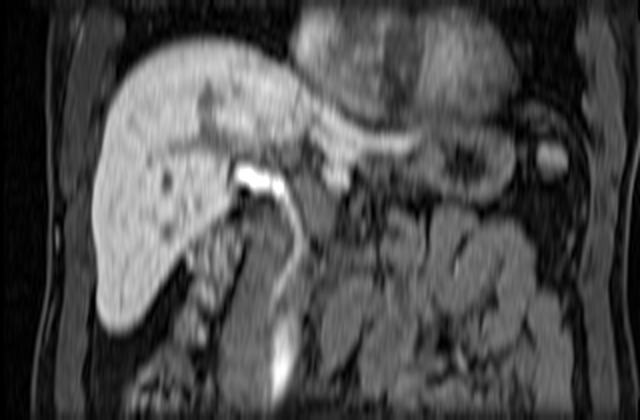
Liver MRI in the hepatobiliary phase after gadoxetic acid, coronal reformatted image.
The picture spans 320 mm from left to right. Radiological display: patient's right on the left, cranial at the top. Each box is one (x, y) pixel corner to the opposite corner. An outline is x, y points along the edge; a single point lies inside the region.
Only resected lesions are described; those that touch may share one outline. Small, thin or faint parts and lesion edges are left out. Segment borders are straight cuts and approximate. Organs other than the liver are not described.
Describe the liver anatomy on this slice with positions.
Segment 1 lies at outline 322,153 325,154 325,166 327,168 345,168 345,173 349,176 348,188 328,187 328,183 320,173 320,169 324,166 324,162 314,159 315,154. Segment 2 occupies outline 315,104 336,105 339,119 350,119 353,126 364,126 367,133 422,133 423,138 413,139 408,153 326,154 320,146 306,145 314,131. Segment 3 occupies outline 327,154 372,154 373,159 363,160 360,167 327,167. Segment 4 occupies outline 271,63 285,71 293,91 308,91 315,99 313,131 308,139 297,139 294,146 262,146 260,120 266,113 260,110 258,99 266,96 264,85. Segment 5 is seen at outline 261,146 262,153 247,153 225,169 227,215 218,223 207,223 202,237 189,239 155,299 143,309 145,320 136,328 105,328 96,306 96,246 90,229 100,147. Segment 8: outline 177,42 242,42 269,64 265,96 257,99 265,113 259,120 260,146 98,145 118,85 145,56 158,56.
This slice passes through no resected lesion.